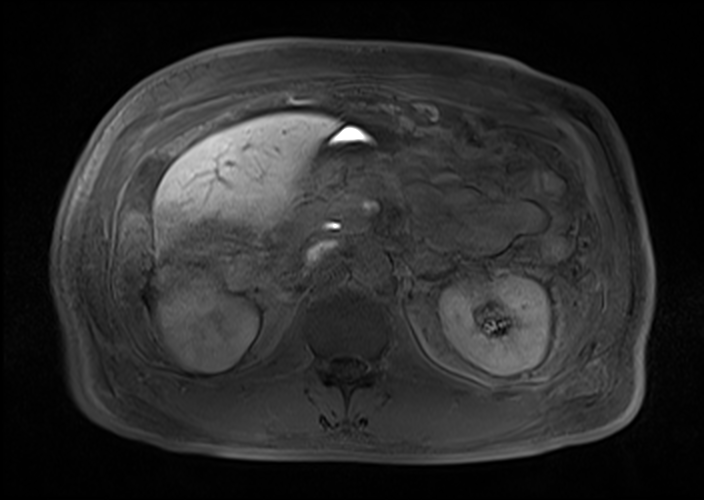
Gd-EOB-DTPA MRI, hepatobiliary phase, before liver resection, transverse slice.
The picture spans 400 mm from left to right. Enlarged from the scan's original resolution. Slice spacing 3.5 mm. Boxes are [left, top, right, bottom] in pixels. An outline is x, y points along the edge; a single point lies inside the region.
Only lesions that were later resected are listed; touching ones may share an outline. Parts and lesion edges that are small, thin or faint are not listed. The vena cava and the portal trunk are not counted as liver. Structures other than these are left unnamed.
The liver is seen at outline 292,112 329,114 341,125 311,160 291,209 279,221 255,228 263,242 263,253 257,269 253,270 253,279 241,289 230,291 223,273 194,273 186,275 167,293 152,289 150,278 160,261 159,257 154,257 154,200 166,170 192,146 226,128 260,116. The right paraspinal muscle group (erector spinae) occupies outline 294,378 307,380 310,390 337,390 341,394 345,415 335,425 322,419 325,431 321,437 258,441 210,433 166,403 154,383 169,382 181,396 190,390 231,392 234,388 273,386. Left paraspinal muscle group (erector spinae): outline 392,386 435,386 456,396 496,400 541,393 535,411 517,427 487,439 436,445 384,441 368,431 365,419 352,415 350,400 356,392 379,388 389,400. The focal liver lesion occupies outline 204,218 231,218 257,230 263,242 263,253 257,269 253,270 253,279 241,289 230,291 223,273 194,273 186,275 167,293 152,289 150,278 158,267 162,250 180,232, measuring 70 mm on this slice, hypointense to the surrounding liver.